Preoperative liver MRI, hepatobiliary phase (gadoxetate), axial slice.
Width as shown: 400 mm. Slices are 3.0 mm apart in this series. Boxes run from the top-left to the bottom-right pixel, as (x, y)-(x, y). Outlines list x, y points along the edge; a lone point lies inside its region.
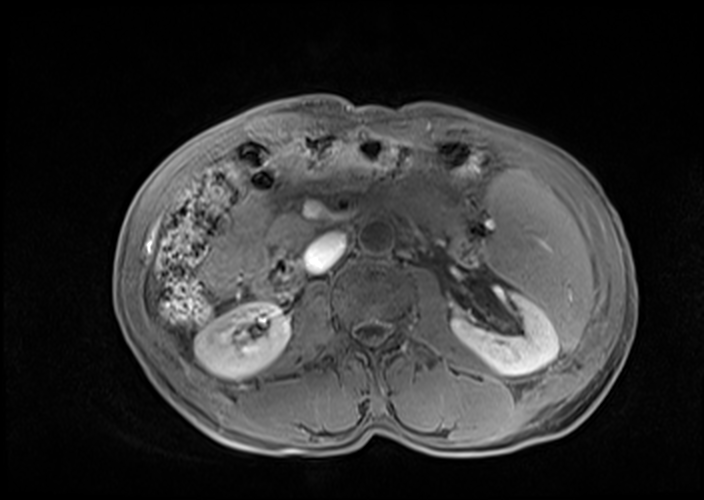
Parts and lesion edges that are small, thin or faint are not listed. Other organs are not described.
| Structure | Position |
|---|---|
| spleen | outline (512, 168) (521, 168) (547, 184) (571, 216) (589, 262) (591, 313) (583, 335) (569, 351) (562, 349) (560, 332) (538, 300) (494, 267) (488, 255) (488, 240) (496, 235) (498, 216) (486, 209) (486, 198) (492, 182) |
| right paraspinal muscle group (erector spinae) | outline (336, 358) (353, 360) (361, 372) (357, 417) (345, 431) (316, 431) (313, 425) (300, 423) (297, 427) (307, 432) (305, 437) (280, 437) (246, 421) (236, 399) (242, 390) (287, 382) (306, 372) (335, 376) |
| left paraspinal muscle group (erector spinae) | outline (404, 356) (423, 358) (430, 366) (439, 364) (446, 374) (459, 376) (470, 384) (481, 382) (497, 386) (507, 398) (507, 417) (495, 429) (474, 435) (467, 441) (448, 441) (445, 429) (408, 429) (386, 389) (388, 364) (394, 358) |